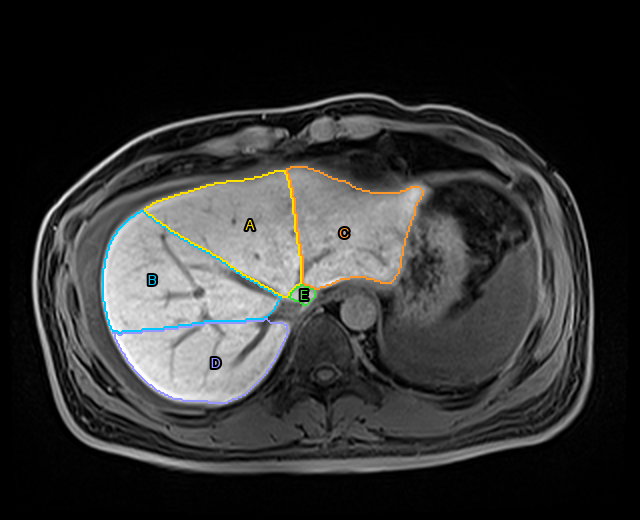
Liver MRI in the hepatobiliary phase after gadoxetic acid, transverse slice, with regions outlined and lettered.
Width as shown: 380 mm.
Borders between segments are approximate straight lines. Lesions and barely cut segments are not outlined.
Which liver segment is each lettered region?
A: segment IV
B: segment VIII
C: segment II
D: segment VII
E: segment I